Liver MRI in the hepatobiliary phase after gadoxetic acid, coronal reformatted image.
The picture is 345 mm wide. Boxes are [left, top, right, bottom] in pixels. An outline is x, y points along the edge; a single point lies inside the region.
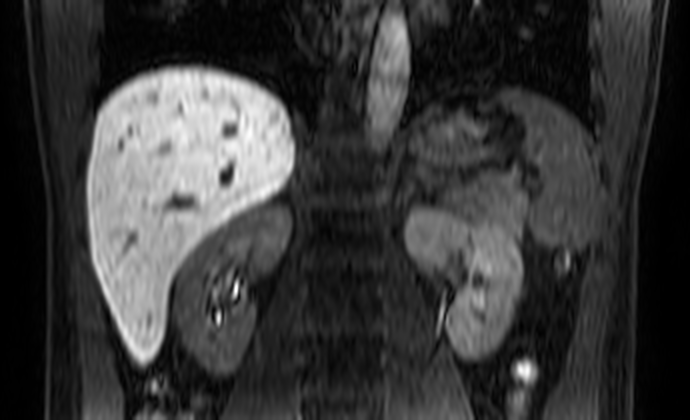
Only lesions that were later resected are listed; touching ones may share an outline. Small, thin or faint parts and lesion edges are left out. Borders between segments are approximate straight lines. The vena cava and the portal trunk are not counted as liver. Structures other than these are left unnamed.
Liver: [88, 64, 293, 363]. The spleen lies at outline 497,92 542,96 574,116 587,137 595,214 586,247 568,243 547,247 534,230 544,173 532,158 526,117 497,103.
This slice passes through no resected lesion.